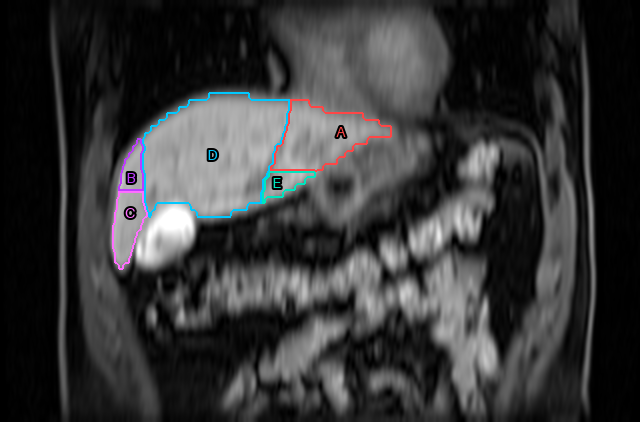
Gadoxetic acid (Gd-EOB-DTPA) enhanced liver MRI, hepatobiliary phase, coronal reconstruction from the axial series, with regions outlined and lettered.
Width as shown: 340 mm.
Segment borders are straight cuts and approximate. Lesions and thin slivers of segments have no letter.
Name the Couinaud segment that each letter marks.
A: segment II
B: segment VIII
C: segment V
D: segment IV
E: segment III